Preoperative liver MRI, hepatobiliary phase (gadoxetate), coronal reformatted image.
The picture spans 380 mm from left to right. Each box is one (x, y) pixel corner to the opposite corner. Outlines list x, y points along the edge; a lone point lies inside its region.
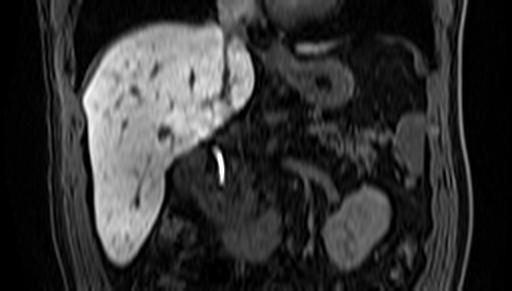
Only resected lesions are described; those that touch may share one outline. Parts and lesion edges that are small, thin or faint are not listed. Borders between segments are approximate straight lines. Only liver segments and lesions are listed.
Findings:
- Segment 1: outline 235,40 238,40 249,53 253,65 251,95 240,108 229,112 223,120 210,120 206,111 208,94 212,82 216,79 216,73 226,63 226,53
- Segment 2: outline 301,44 328,44 329,47 324,52 301,52
- Segment 5: outline 84,105 205,105 208,121 223,121 221,128 211,130 207,140 197,140 190,149 171,158 163,170 163,196 157,213 143,241 126,262 115,262 100,237
- Segment 8: outline 165,20 170,20 172,24 212,24 221,33 223,63 211,82 205,104 84,104 84,94 108,49 127,32 135,32 145,24 163,24